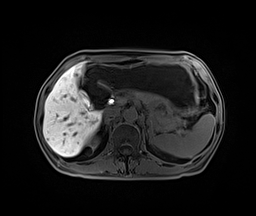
Preoperative liver MRI, hepatobiliary phase (gadoxetate), transverse slice.
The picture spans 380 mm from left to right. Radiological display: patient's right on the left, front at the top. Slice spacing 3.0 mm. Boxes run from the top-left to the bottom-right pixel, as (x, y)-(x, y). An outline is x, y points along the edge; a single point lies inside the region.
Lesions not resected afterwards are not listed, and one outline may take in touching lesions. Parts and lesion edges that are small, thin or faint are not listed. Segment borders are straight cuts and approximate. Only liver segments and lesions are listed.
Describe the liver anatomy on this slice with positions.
Segment IV is seen at outline (84, 61) (87, 61) (78, 66) (75, 71) (74, 79) (65, 71) (67, 69) (73, 66) (75, 66) (79, 63). Segment V is seen at outline (63, 72) (65, 72) (74, 80) (79, 99) (85, 109) (90, 113) (93, 111) (97, 111) (100, 114) (43, 125) (43, 120) (46, 114) (46, 99). Segment VI: outline (98, 115) (101, 115) (100, 122) (91, 136) (85, 141) (82, 149) (76, 155) (65, 157) (56, 152) (46, 143) (43, 134) (44, 126).